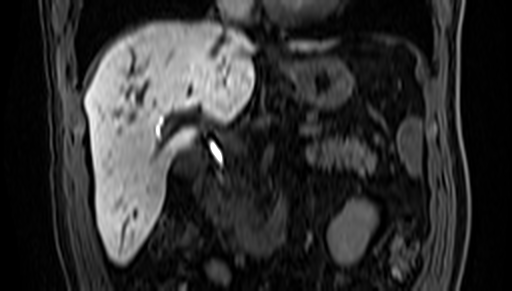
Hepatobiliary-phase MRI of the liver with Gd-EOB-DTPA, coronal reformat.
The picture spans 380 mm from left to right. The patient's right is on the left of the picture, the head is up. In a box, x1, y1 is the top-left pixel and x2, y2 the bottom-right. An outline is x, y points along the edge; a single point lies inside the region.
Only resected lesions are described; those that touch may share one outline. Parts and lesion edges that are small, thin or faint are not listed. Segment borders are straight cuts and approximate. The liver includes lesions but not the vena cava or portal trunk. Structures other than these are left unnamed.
The liver is seen at box x1=84 y1=20 x2=253 y2=262 and point (305, 46). The spleen occupies x1=398 y1=117 x2=421 y2=173.